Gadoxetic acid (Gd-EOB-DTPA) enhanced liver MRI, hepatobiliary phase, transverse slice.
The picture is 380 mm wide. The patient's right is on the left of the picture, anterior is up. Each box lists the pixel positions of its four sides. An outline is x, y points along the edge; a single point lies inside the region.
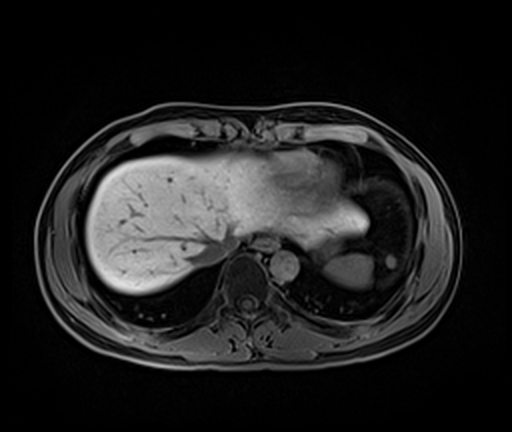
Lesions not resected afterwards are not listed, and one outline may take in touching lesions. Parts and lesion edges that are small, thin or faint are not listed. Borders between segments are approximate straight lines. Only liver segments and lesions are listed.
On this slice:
- Segment 2: outline (226, 158) (255, 158) (263, 162) (269, 170) (271, 183) (298, 204) (305, 204) (316, 210) (327, 210) (336, 204) (349, 202) (365, 216) (367, 227) (355, 233) (328, 235) (315, 245) (304, 245) (289, 233) (275, 229) (230, 233)
- Segment 4: outline (158, 156) (177, 156) (188, 160) (225, 158) (229, 231) (221, 239) (204, 237) (167, 203) (120, 167) (132, 160)
- Segment 7: outline (116, 252) (183, 254) (191, 256) (191, 269) (181, 277) (149, 291) (122, 291) (102, 279) (90, 257) (90, 254)
- Segment 8: outline (116, 168) (127, 172) (199, 232) (205, 238) (203, 249) (195, 255) (167, 251) (90, 253) (86, 241) (88, 212) (98, 186)